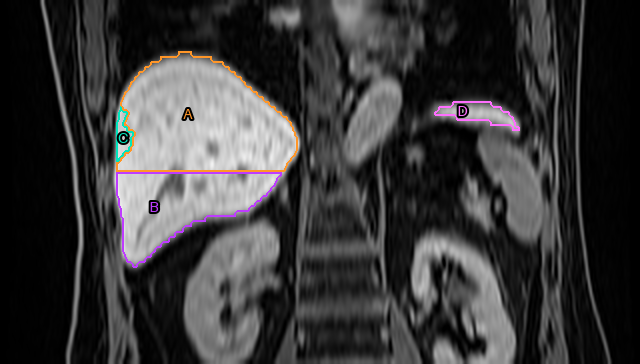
Liver MRI in the hepatobiliary phase after gadoxetic acid, coronal reformat, with lettered outlines.
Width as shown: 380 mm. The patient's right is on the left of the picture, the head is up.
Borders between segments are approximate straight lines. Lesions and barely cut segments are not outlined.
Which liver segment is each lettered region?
A: Couinaud segment VII
B: Couinaud segment VI
C: Couinaud segment VIII
D: Couinaud segment II